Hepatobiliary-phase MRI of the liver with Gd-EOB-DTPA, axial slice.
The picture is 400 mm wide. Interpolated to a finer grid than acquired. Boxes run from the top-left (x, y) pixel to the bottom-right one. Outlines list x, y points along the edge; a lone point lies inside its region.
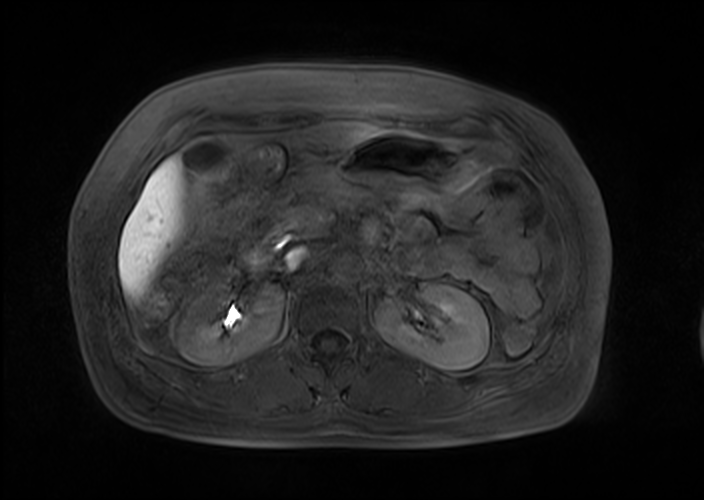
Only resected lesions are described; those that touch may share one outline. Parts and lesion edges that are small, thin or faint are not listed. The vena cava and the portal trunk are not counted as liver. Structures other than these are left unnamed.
{"liver": "(120, 158) to (185, 297)", "right paraspinal muscle group": "(264, 389)", "left paraspinal muscle group": "(388, 387)"}
No lesion that was later resected is cut by this slice.